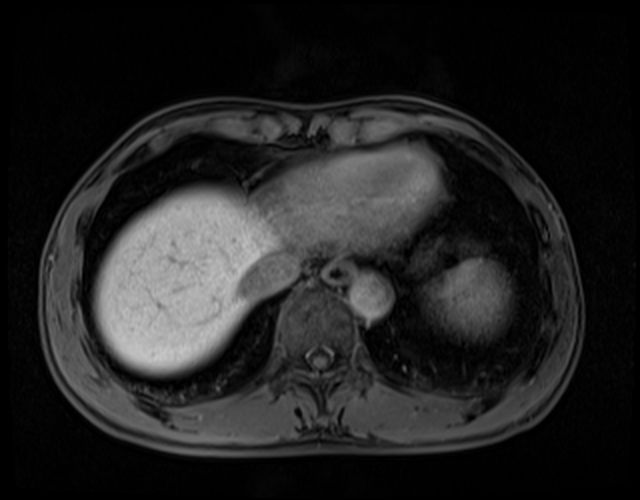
Gd-EOB-DTPA MRI, hepatobiliary phase, before liver resection, transverse slice.
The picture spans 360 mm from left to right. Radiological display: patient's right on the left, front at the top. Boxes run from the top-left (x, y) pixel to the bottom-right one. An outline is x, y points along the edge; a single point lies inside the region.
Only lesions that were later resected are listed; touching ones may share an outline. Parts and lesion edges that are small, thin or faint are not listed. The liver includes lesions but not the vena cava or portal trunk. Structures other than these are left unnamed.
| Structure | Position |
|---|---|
| liver | outline 196,190 221,192 239,202 275,234 281,247 262,253 235,282 235,291 247,300 247,309 239,325 217,351 181,371 138,371 110,347 100,327 96,317 96,280 116,238 138,214 158,200 174,196 181,200 |
| spleen | outline 474,260 495,264 505,280 501,311 493,325 481,333 468,333 440,319 436,311 440,282 450,272 |